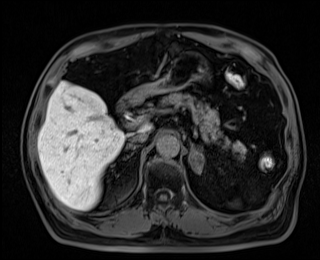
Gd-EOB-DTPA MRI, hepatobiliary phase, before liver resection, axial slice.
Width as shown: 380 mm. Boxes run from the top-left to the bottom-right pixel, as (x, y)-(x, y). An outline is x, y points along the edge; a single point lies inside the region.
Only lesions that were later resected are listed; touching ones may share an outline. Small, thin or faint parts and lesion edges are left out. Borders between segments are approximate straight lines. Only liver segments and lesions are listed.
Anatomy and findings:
- Segment I: (137, 123)-(153, 133)
- Segment IV: outline (61, 81) (67, 81) (76, 86) (86, 87) (96, 93) (104, 103) (114, 122) (51, 98) (52, 93)
- Segment V: outline (50, 98) (114, 123) (115, 126) (125, 135) (124, 142) (114, 158) (110, 162) (41, 167) (38, 152) (38, 136) (41, 127) (47, 119)
- Segment VI: (42, 163)-(108, 211)